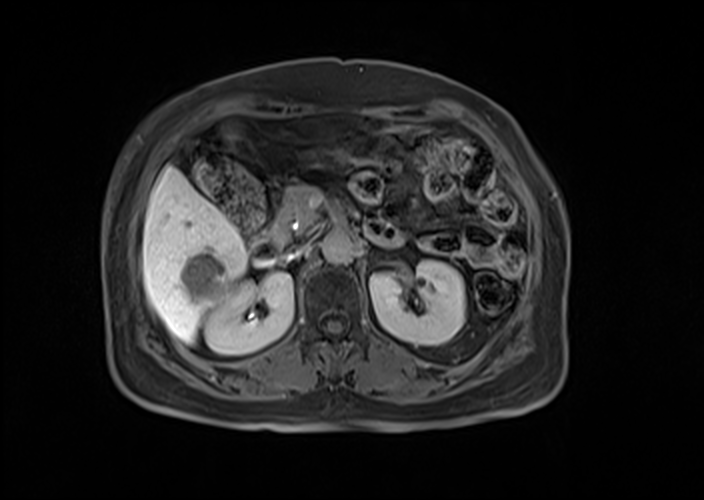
Gadoxetic acid (Gd-EOB-DTPA) enhanced liver MRI, hepatobiliary phase, axial slice.
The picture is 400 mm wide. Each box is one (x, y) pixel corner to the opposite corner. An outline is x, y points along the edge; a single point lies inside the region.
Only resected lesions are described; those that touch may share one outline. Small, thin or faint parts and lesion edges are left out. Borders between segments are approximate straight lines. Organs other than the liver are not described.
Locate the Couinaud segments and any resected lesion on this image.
Couinaud segment V occupies outline 168,162 204,200 233,224 245,244 247,257 142,259 146,208 154,182. Couinaud segment VI: outline 202,258 247,258 247,271 201,316 197,343 188,345 178,339 150,307 144,293 144,260.